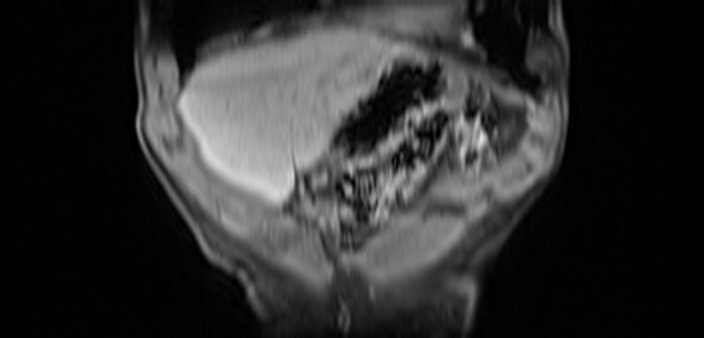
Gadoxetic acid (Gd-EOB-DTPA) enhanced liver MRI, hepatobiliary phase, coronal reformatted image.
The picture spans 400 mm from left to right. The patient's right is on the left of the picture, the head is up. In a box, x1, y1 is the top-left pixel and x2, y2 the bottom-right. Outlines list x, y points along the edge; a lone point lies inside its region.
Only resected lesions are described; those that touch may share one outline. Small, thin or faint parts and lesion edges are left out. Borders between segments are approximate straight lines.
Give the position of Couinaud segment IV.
Outline 307,32 307,72 315,77 297,91 289,122 293,188 286,200 269,200 241,189 204,162 184,107 202,98 207,79 246,63 261,42 290,42.
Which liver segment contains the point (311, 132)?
Couinaud segment III.
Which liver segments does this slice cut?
Couinaud segments II, III, IV and VIII.
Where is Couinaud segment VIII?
Outline 234,48 251,48 251,56 246,62 235,62 232,68 221,68 207,78 201,98 185,105 183,115 178,101 188,80 203,63 212,63 215,58 232,53.
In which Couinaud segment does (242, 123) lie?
Couinaud segment IV.